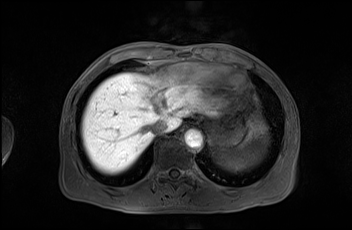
Gadoxetic acid (Gd-EOB-DTPA) enhanced liver MRI, hepatobiliary phase: 7 axial slices through the liver, ordered from head to feet.
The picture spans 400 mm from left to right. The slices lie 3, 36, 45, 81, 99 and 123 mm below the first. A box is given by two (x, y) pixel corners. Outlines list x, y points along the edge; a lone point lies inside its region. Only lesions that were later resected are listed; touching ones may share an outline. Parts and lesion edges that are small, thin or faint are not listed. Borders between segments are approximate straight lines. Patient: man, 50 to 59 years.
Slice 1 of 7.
Cuts Couinaud segments I, II, IV, VII and VIII.
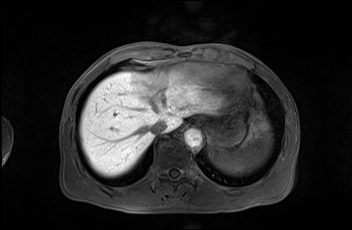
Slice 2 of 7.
Cuts Couinaud segments I, II, IV, VII and VIII.
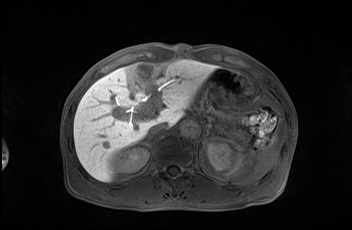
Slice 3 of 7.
Cuts Couinaud segments I, III, IV, VII and VIII. Lesion at (134, 63)-(154, 83), located in Couinaud segment IV, 25 mm across on this slice, darker than the surrounding parenchyma.
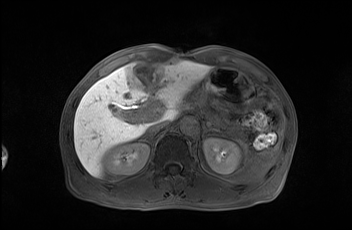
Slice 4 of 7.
Cuts Couinaud segments I, III, IV, V and VI. Lesion at (132, 63)-(157, 87), in Couinaud segment IV, longest diameter 33 mm here, hypointense relative to the liver.
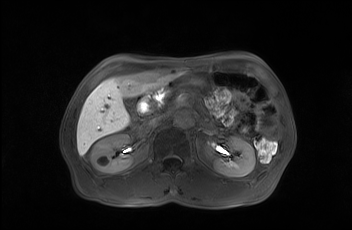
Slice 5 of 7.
Cuts Couinaud segments III, IV, V and VI.
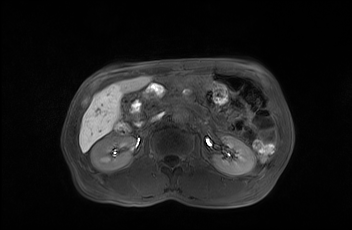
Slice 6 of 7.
Cuts Couinaud segments IV, V and VI.
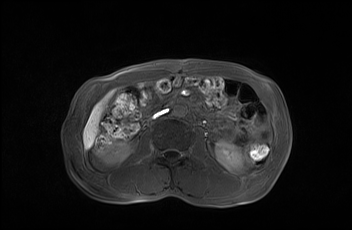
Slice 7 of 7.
Cuts the liver.
Summary: lesion in Couinaud segment IV, up to 33 mm across; later resected. Histology of the resected specimen: intrahepatic cholangiocarcinoma.